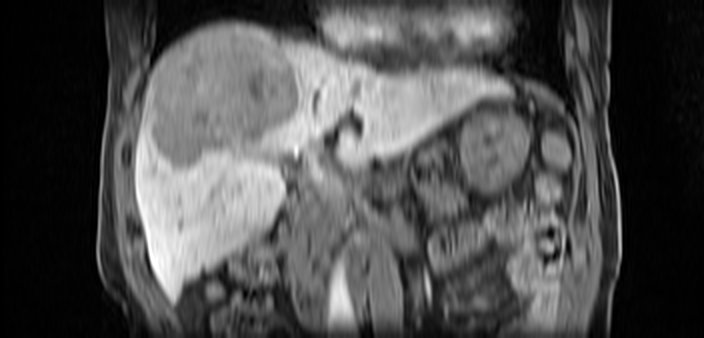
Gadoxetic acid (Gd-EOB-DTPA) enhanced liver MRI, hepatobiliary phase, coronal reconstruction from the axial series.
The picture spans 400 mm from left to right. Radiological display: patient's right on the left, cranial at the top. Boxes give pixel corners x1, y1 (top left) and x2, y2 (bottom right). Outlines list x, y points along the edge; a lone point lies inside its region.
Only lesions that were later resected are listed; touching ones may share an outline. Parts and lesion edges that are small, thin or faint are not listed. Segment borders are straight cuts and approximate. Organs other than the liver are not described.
Anatomy and findings:
- Segment I (caudate lobe): outline 343,116 351,116 353,125 369,149 371,157 368,173 351,173 348,168 342,167 336,143 340,135 338,122
- Segment II (left lateral section, superior): outline 359,63 375,74 406,74 409,69 490,69 495,79 506,79 513,85 515,93 483,94 414,142 365,142 360,122 352,115
- Segment III (left lateral section, inferior): outline 366,143 409,143 409,146 400,152 391,152 389,157 372,157
- Segment IV (left medial section): outline 319,42 331,58 357,64 357,88 351,115 343,115 332,131 311,137 318,104
- Segment V (right anterior section, inferior): outline 138,153 297,153 297,157 275,165 285,183 269,225 253,231 235,252 227,252 200,274 185,279 171,300 148,252 136,194
- Segment VIII (right anterior section, superior): outline 203,21 258,21 260,26 274,26 277,32 300,32 309,42 317,43 317,104 310,142 297,152 138,152 154,64 171,42
- Focal liver lesion: outline 193,32 266,32 273,51 287,54 299,98 289,120 265,131 258,147 203,152 196,168 175,168 168,157 162,157 152,135 152,75 168,48 176,48; located in segment VIII; measuring 92 mm on this slice